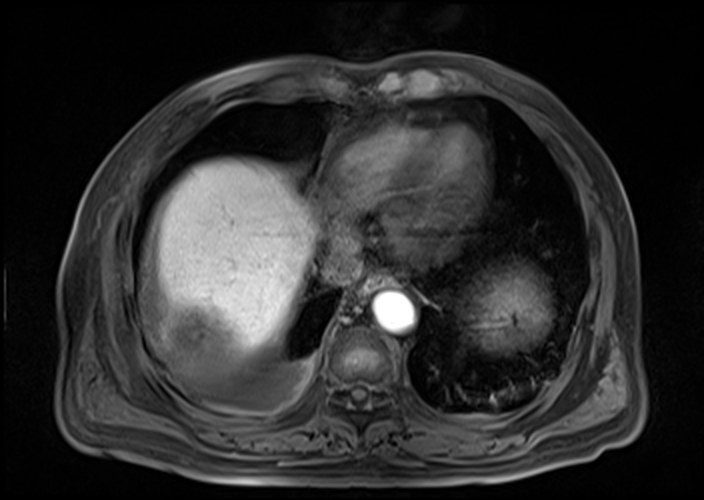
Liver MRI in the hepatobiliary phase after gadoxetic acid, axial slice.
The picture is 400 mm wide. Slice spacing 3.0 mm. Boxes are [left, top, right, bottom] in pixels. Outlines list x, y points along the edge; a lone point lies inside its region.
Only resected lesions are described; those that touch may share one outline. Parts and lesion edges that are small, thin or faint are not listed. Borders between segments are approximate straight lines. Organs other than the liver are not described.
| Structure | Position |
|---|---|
| segment IV (left medial section) | (261, 191) |
| segment VII (right posterior section, superior) | (209, 330) |
| segment VIII (right anterior section, superior) | (203, 238) |
| hepatic lesion | [164, 300, 231, 375]; located in segment VII; longest diameter 44 mm here; hypointense to the surrounding liver |